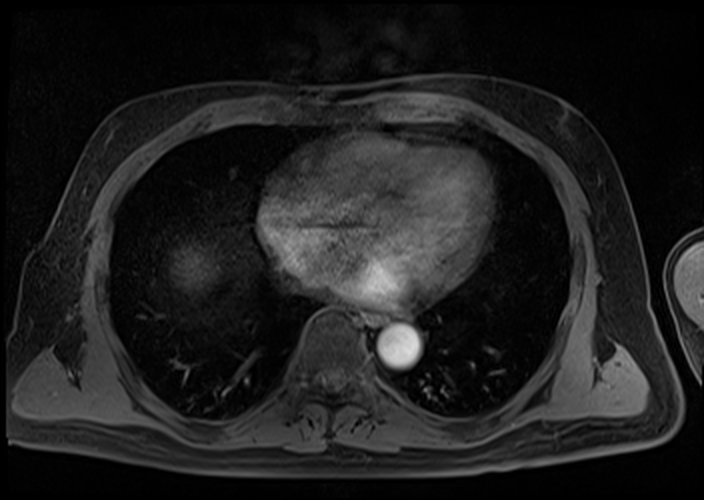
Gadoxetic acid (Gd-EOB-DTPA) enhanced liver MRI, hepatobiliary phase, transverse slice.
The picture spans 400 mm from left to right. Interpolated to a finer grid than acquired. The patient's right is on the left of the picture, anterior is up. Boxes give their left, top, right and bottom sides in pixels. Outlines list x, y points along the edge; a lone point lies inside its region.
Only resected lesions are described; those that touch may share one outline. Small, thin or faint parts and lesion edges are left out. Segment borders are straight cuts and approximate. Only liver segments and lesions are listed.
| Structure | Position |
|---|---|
| segment VIII | (192, 273) |
No lesion that was later resected is cut by this slice.